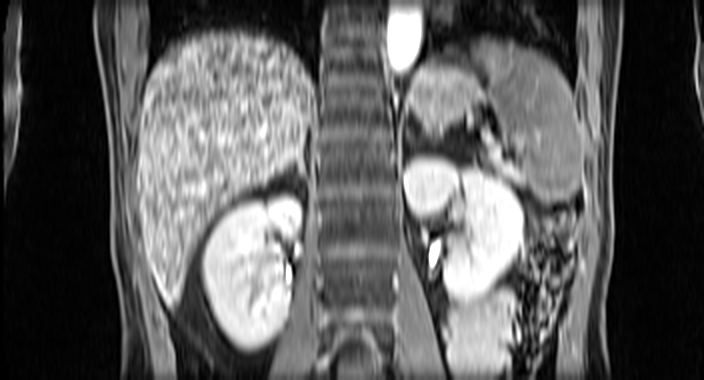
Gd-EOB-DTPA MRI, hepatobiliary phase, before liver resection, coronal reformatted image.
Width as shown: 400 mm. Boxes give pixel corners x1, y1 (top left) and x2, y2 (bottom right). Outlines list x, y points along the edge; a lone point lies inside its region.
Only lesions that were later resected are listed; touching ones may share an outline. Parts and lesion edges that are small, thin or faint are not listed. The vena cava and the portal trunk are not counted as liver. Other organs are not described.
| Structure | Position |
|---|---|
| liver | outline 203,26 242,26 251,37 268,37 294,53 301,77 309,80 307,130 303,151 287,152 275,178 251,178 248,194 235,194 228,205 217,207 217,215 203,217 179,304 167,305 148,267 138,204 144,96 162,54 196,37 |
| spleen | outline 495,53 524,53 527,58 546,63 559,75 577,143 575,178 564,200 545,200 542,194 536,193 518,133 510,117 500,109 502,101 496,98 |
No lesion that was later resected is cut by this slice.